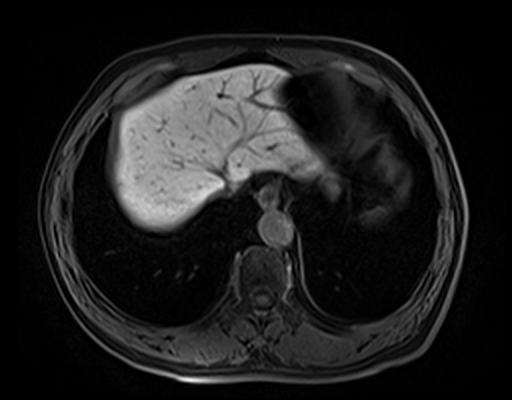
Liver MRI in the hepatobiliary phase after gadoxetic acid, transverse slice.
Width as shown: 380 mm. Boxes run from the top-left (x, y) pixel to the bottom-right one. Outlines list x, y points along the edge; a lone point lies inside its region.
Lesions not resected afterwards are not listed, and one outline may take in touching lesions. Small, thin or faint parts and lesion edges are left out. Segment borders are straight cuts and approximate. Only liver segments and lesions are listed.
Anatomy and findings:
- Segment II (left lateral section, superior): outline 246,64 267,64 287,72 275,88 277,107 291,120 301,139 319,158 323,173 302,177 283,169 256,169 243,179 228,177 210,74
- Segment IV (left medial section): outline 202,74 209,74 229,179 220,177 122,121 122,116 130,108 155,96 174,82
- Segment VII (right posterior section, superior): outline 190,202 201,203 183,221 176,223 173,227 166,227 165,229 142,225 141,223 138,223 128,211 128,208 167,206 168,204 189,204
- Segment VIII (right anterior section, superior): outline 122,122 217,174 223,180 223,185 203,201 126,209 120,201 114,177
This slice passes through no resected lesion.